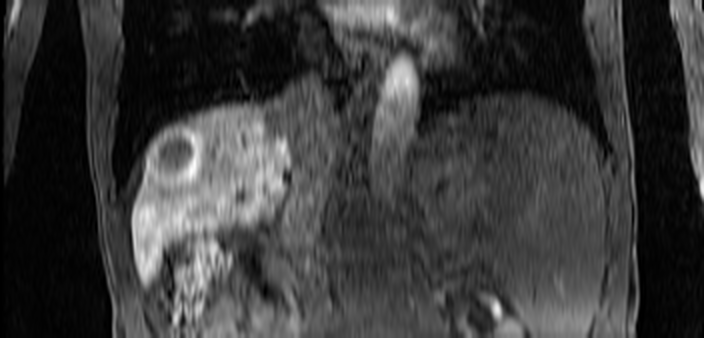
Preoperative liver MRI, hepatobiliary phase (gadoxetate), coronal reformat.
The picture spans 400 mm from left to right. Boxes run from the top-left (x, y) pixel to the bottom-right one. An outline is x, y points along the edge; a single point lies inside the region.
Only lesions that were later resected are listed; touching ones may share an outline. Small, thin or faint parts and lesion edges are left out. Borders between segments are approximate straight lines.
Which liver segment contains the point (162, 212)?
S5.
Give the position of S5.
Outline 141,184 289,188 283,204 260,221 159,242 155,278 149,289 142,289 132,241 132,212.
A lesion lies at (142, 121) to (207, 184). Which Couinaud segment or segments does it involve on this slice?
S8.
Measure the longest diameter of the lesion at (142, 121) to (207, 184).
About 40 mm.
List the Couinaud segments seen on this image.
S5 and S8.
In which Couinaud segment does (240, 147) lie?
S8.